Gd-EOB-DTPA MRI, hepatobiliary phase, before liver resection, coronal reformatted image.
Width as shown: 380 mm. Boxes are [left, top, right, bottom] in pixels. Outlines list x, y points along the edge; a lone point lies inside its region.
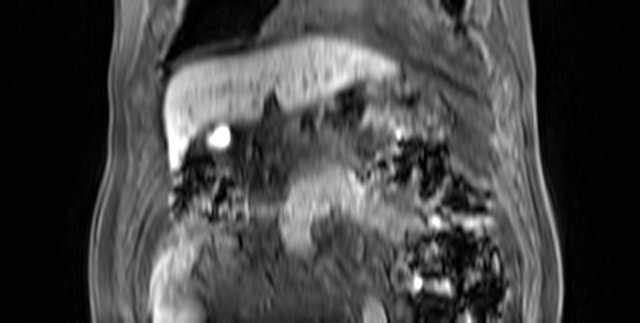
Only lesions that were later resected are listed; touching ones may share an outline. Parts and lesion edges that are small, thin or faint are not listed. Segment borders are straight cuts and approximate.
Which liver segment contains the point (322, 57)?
Couinaud segment II.
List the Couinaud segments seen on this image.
Couinaud segments II, III, IV and V.
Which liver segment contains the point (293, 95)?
Couinaud segment III.
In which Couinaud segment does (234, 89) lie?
Couinaud segment IV.